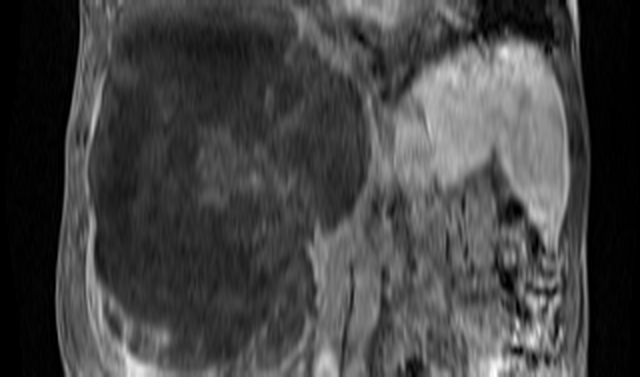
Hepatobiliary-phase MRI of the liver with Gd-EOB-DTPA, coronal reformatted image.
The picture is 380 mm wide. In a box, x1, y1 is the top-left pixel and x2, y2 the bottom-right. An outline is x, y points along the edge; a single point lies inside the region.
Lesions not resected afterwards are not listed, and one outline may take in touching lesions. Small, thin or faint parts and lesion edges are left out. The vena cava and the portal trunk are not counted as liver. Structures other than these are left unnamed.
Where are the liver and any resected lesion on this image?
The liver lies at x1=84 y1=0 x2=569 y2=376. The hepatic lesion is seen at x1=88 y1=0 x2=371 y2=376, measuring 247 mm on this slice, hypointense to the surrounding liver.